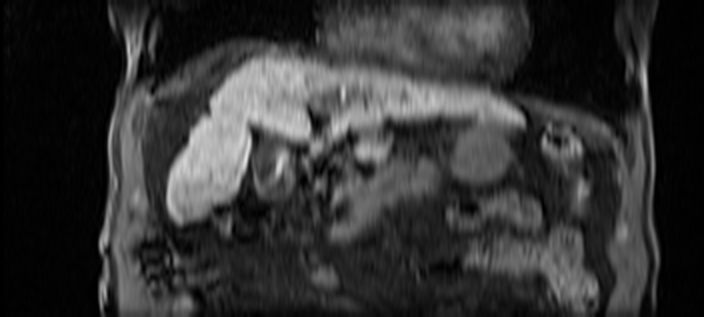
Gadoxetic acid (Gd-EOB-DTPA) enhanced liver MRI, hepatobiliary phase, coronal reconstruction from the axial series.
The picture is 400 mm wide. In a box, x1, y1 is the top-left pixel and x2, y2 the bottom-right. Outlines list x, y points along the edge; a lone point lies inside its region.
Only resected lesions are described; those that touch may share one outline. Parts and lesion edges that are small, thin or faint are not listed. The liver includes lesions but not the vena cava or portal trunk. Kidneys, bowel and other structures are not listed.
Liver: outline 267,53 333,69 362,63 439,85 491,85 523,120 387,115 373,122 393,133 387,157 358,157 354,126 320,152 308,151 309,136 249,126 247,162 233,194 194,221 177,221 168,209 176,159 230,75. Focal liver lesion: outline 371,127 382,127 388,132 393,138 393,146 384,152 367,152 364,147 359,147 358,144 364,141 360,133 368,132, 20 mm across on this slice.